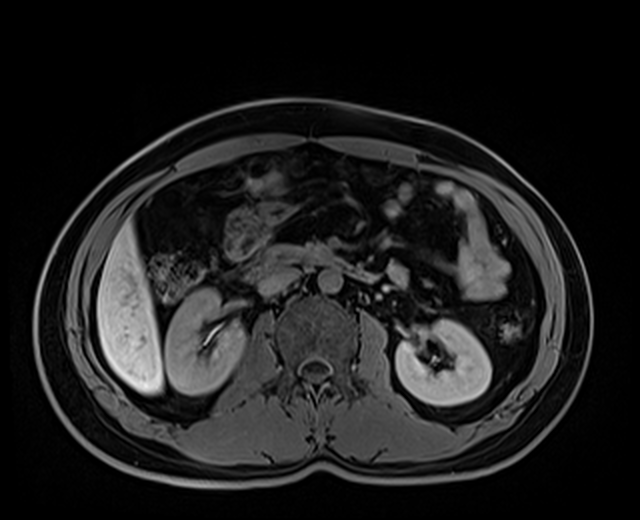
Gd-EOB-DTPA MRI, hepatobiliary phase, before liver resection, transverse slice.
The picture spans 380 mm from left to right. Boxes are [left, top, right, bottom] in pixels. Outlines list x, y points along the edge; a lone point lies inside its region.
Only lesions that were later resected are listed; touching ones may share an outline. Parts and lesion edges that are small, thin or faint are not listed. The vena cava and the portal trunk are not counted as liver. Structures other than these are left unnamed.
Liver: [98, 224, 161, 393]. The right paraspinal musculature lies at [176, 398, 311, 463]. The left paraspinal musculature occupies [324, 396, 461, 461].
No lesion that was later resected is cut by this slice.